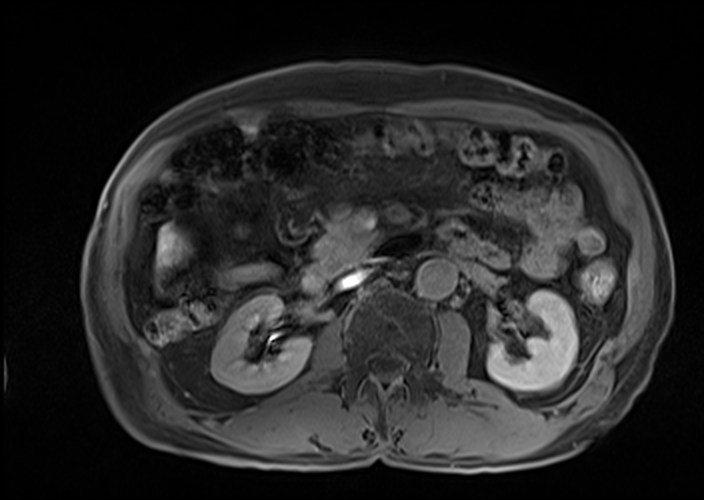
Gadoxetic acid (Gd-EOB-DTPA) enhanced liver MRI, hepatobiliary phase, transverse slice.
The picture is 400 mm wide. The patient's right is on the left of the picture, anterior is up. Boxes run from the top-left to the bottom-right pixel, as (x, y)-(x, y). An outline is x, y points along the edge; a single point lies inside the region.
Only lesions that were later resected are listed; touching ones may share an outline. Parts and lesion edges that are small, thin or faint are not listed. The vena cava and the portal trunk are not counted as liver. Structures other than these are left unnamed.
Liver: outline (164, 224) (169, 224) (175, 230) (179, 241) (183, 244) (183, 255) (171, 265) (164, 265) (160, 261) (160, 254) (158, 253) (160, 228). The right back muscle group (paraspinal) is seen at outline (306, 392) (331, 392) (344, 408) (356, 400) (369, 404) (373, 417) (369, 429) (361, 434) (361, 439) (367, 443) (359, 453) (338, 455) (315, 441) (315, 453) (264, 453) (227, 437) (224, 439) (222, 424) (236, 414) (283, 406). The left back muscle group (paraspinal) lies at outline (432, 398) (441, 398) (452, 406) (523, 404) (537, 410) (547, 420) (547, 427) (537, 441) (515, 451) (455, 455) (446, 455) (443, 451) (402, 453) (396, 447) (398, 436) (386, 423) (390, 406) (404, 402) (421, 406).
No lesion that was later resected is cut by this slice.